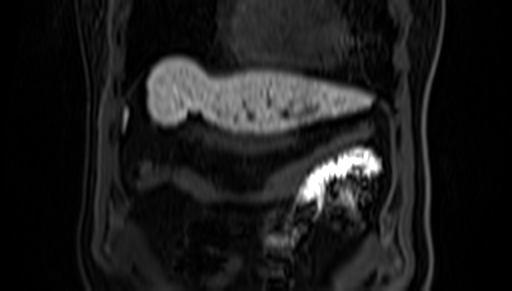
Liver MRI in the hepatobiliary phase after gadoxetic acid, coronal reformatted image.
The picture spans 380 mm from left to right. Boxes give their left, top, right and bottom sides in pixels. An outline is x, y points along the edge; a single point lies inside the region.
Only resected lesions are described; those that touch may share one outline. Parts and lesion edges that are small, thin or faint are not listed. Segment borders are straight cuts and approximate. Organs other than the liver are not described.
S2 lies at (252, 82). S3: (238, 114). S4 is seen at (175, 86).
This slice passes through no resected lesion.